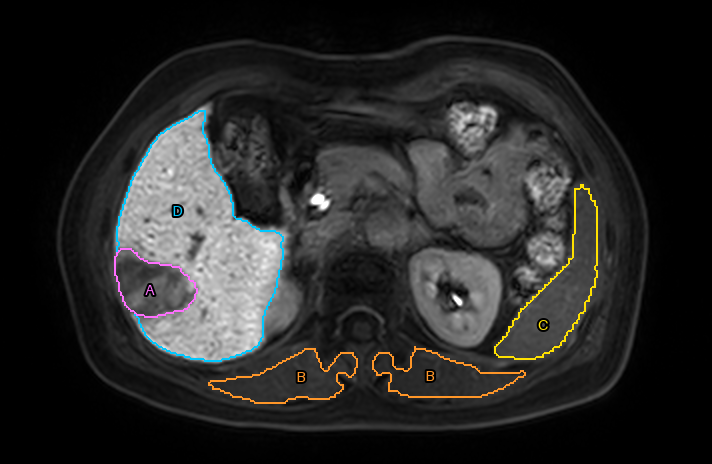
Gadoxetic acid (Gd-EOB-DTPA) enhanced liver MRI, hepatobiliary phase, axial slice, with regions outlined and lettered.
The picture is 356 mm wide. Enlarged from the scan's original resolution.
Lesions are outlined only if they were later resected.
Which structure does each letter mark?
A: hepatic lesion (later resected)
B: paraspinal muscle group
C: spleen
D: liver